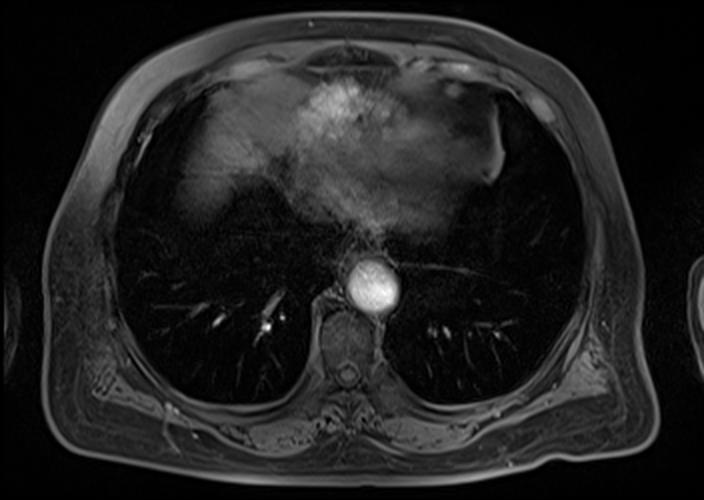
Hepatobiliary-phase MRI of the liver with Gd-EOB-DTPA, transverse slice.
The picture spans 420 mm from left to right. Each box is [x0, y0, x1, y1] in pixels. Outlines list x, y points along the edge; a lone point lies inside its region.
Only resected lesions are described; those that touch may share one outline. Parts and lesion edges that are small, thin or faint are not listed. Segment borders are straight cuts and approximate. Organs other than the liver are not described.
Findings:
- Segment II: (335, 104)